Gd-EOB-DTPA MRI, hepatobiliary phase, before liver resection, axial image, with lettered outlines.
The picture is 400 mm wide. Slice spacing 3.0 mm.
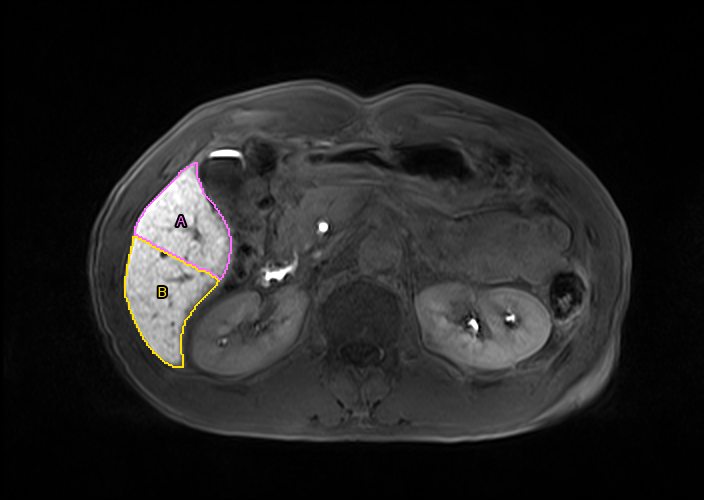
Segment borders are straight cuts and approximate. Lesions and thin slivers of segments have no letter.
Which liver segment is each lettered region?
A: Couinaud segment V
B: Couinaud segment VI